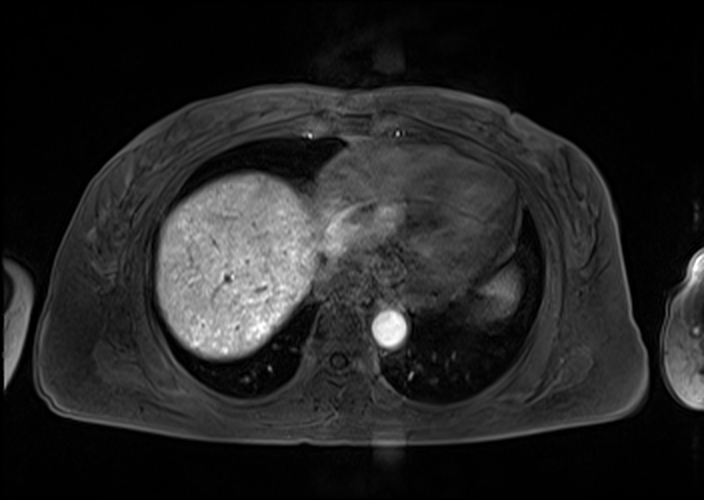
Hepatobiliary-phase MRI of the liver with Gd-EOB-DTPA, axial slice.
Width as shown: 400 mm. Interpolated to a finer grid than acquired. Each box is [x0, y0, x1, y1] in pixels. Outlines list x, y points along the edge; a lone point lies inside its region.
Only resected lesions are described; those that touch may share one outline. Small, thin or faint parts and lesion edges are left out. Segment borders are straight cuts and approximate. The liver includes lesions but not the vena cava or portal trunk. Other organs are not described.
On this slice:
- Liver: [156, 168, 323, 361]
No resected lesion lies on this slice.